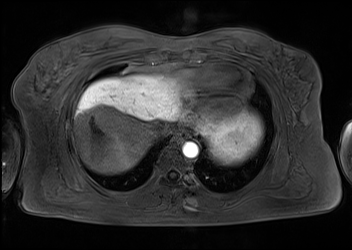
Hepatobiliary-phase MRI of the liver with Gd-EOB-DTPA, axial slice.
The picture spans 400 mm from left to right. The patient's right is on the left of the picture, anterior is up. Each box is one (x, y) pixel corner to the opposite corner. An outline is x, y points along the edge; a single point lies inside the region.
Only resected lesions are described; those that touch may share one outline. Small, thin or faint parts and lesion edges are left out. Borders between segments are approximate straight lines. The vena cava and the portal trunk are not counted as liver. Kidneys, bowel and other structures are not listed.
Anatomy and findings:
- Liver: (73, 76) to (179, 172) and (200, 113) to (262, 162)
- Hepatic lesion: (73, 103) to (152, 169); located in segment VII with extension into segment VIII; 91 mm across on this slice; darker than the surrounding parenchyma